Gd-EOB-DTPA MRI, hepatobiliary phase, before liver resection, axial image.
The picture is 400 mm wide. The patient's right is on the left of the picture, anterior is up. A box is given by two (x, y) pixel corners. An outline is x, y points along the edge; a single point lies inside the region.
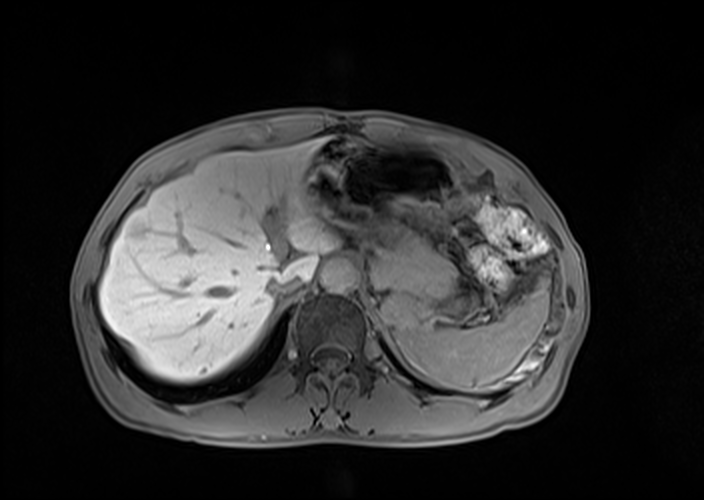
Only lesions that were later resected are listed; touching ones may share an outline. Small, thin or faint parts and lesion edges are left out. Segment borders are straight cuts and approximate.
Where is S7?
Outline (250, 288) (265, 288) (271, 298) (271, 309) (255, 339) (225, 367) (191, 381) (162, 377) (146, 369) (138, 359) (136, 348) (110, 327) (100, 305).
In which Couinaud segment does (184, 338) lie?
S7.
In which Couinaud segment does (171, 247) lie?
S8.
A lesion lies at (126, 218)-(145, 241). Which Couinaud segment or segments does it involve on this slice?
S8.
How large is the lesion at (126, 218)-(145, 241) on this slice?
About 14 mm.
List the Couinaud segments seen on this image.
S1, S3, S4, S7 and S8.
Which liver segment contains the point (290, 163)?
S3.